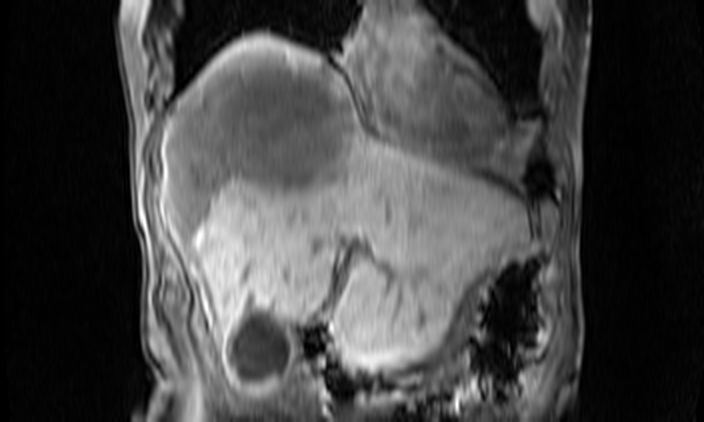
Gadoxetic acid (Gd-EOB-DTPA) enhanced liver MRI, hepatobiliary phase, coronal reformat.
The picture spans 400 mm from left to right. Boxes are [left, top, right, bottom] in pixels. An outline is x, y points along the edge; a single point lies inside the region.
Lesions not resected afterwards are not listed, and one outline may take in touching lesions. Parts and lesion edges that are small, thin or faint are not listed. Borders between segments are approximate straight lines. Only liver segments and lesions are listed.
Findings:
- Segment II: outline 386,148 404,148 421,158 434,158 441,169 460,169 467,179 480,179 483,185 502,190 510,200 518,200 525,207 529,233 523,252 367,253 366,248 384,230 384,201 390,193
- Segment III: outline 369,253 526,253 527,257 511,257 500,268 491,268 480,284 473,284 455,307 451,325 425,349 426,358 359,368 344,357 342,338 330,325 330,312 346,275 357,264 368,264
- Segment IV: outline 309,52 351,91 367,141 385,148 389,193 383,201 383,230 370,247 356,236 331,244 327,299 295,321 254,301 270,294 268,275 274,267 284,133 292,114 294,75 288,54
- Segment V: outline 207,274 266,274 269,294 263,294 260,300 251,300 226,331 217,331
- Segment VIII: outline 249,32 274,32 309,48 308,52 287,54 293,75 289,85 291,114 283,133 283,183 275,212 273,267 268,274 205,274 174,241 160,204 164,127 180,96 206,64
- Liver lesion: outline 235,58 318,63 353,106 357,130 347,146 355,151 345,154 353,162 291,199 229,184 231,193 215,199 209,220 199,222 203,246 187,252 164,199 172,117 208,83 208,69; in segment VIII, partly also segment IV; measuring 130 mm on this slice; hypointense to the surrounding liver